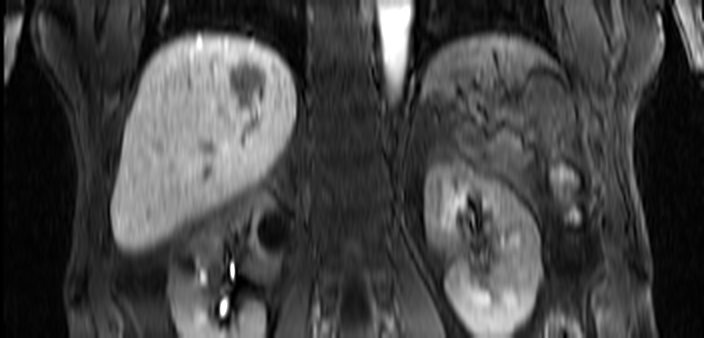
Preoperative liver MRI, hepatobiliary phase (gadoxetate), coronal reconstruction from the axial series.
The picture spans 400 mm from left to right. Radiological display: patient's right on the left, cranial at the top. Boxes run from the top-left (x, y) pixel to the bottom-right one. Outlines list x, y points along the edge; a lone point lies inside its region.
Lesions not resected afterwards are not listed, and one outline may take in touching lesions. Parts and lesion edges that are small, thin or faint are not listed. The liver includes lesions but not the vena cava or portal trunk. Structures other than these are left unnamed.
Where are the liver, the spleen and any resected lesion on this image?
The liver is seen at outline 181,37 242,37 245,42 271,48 289,70 295,91 291,130 277,157 254,184 203,210 200,216 181,221 166,237 141,252 126,252 116,241 112,225 112,196 124,133 148,64 160,48. The spleen is seen at outline 457,127 480,127 480,131 475,131 473,133 473,135 477,138 477,141 472,142 470,147 463,147 462,138 458,135 456,130 and outline 531,79 552,79 561,91 565,107 565,120 561,122 564,131 547,136 540,130 538,112 533,110 530,101 524,98 524,91. Liver lesion: outline 243,58 256,58 263,70 263,93 254,105 237,105 232,91 228,88 230,70, 29 mm across on this slice, hypointense relative to the liver.